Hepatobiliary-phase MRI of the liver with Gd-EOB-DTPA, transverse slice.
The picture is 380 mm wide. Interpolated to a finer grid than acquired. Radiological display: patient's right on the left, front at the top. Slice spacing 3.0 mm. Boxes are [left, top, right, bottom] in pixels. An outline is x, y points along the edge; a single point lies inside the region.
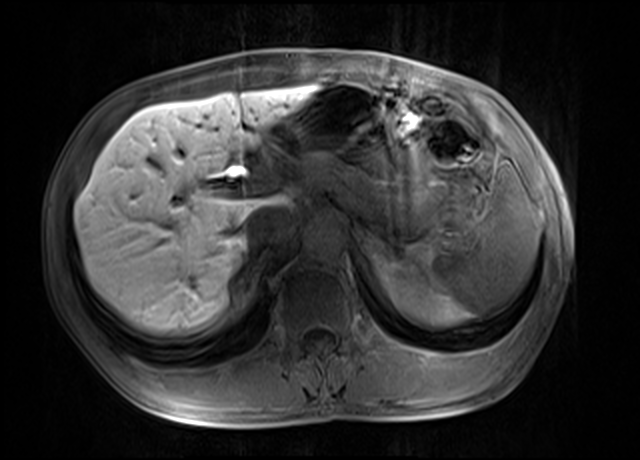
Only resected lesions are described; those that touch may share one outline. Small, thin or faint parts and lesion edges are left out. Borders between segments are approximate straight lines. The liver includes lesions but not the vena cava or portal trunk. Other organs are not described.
Liver: outline 302,86 313,89 263,127 242,113 241,147 191,184 192,192 217,190 224,198 263,202 283,194 289,200 247,212 241,225 249,245 225,282 225,303 189,327 152,329 132,321 94,287 76,225 76,202 110,140 138,112 162,104. The spleen occupies outline 502,160 511,162 511,169 529,200 539,228 539,241 521,287 499,307 472,309 446,285 440,273 440,260 465,260 488,233 494,209 496,172.
No resected lesion lies on this slice.